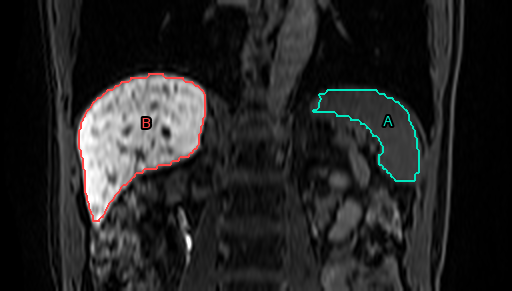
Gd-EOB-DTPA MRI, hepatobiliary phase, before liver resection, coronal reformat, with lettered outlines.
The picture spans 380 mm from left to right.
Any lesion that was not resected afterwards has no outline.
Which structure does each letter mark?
A: spleen
B: liver